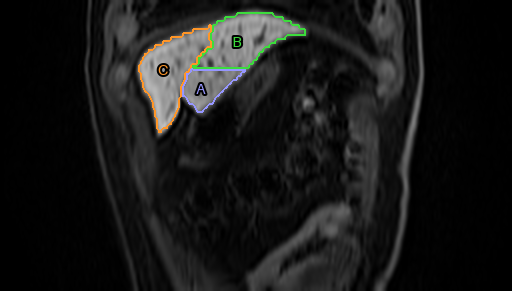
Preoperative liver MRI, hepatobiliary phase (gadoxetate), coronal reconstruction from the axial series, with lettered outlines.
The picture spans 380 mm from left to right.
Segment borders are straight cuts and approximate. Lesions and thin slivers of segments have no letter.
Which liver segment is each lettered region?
A: segment III (left lateral section, inferior)
B: segment II (left lateral section, superior)
C: segment IV (left medial section)